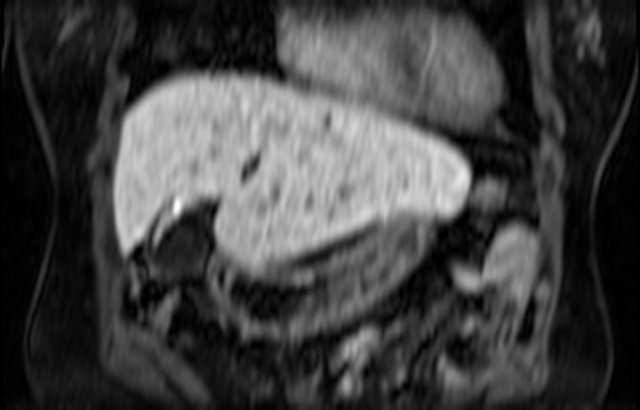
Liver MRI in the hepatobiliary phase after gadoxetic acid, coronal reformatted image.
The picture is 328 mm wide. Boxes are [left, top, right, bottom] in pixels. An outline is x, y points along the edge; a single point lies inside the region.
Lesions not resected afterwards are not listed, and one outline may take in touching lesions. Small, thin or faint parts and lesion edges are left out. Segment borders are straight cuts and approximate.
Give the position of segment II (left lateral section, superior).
Outline 316,96 362,96 365,103 384,103 387,109 400,109 411,123 424,123 427,130 436,130 439,137 460,144 467,156 284,156 291,143 298,143 306,135.
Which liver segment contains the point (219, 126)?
Segment IV (left medial section).
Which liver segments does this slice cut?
Segments II, III, IV, V and VIII.
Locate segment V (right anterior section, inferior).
Outline 115,170 122,171 125,178 132,178 135,185 144,185 145,196 157,212 145,237 139,240 126,259 120,258 116,237 118,227 114,223 112,210.